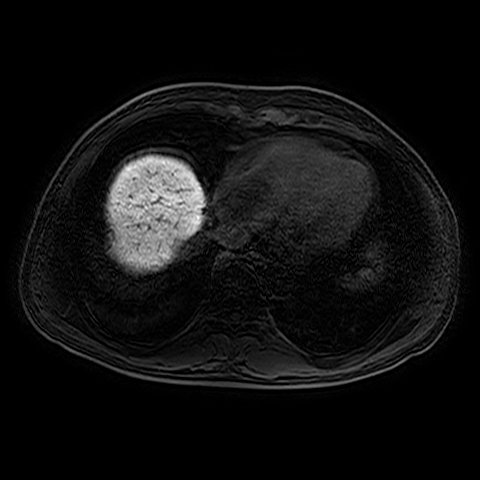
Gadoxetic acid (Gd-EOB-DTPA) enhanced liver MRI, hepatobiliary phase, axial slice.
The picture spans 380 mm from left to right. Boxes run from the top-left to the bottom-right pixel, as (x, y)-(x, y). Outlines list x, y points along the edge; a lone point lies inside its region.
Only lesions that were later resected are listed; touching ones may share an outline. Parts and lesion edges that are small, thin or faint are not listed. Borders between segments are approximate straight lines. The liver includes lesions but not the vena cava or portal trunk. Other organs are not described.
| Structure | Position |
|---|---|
| liver | (107, 156)-(203, 269) |
| liver lesion | (172, 240)-(183, 251); lying in segment 7; longest diameter 10 mm here; hypointense to the surrounding liver |